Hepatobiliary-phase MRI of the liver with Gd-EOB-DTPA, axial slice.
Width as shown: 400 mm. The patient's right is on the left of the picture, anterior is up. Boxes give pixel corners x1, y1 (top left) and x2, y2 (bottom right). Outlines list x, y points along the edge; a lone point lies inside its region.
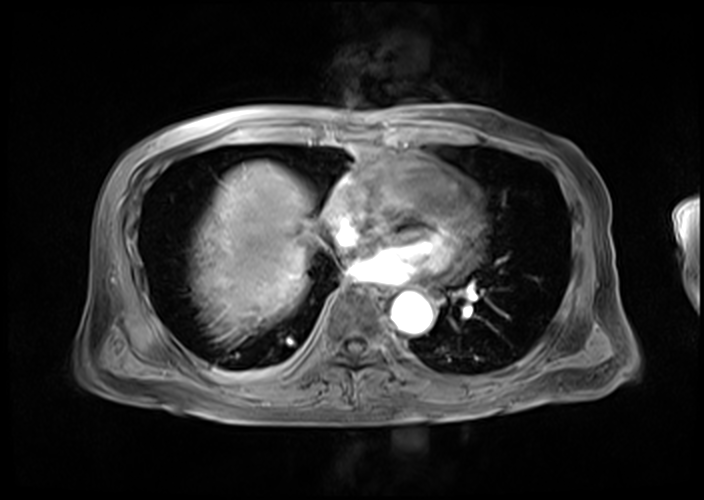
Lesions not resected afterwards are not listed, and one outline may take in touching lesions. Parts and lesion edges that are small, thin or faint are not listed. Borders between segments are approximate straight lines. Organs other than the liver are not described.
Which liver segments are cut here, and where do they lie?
Segment 7 occupies outline 292,286 305,286 305,291 299,296 295,307 285,317 276,319 271,325 253,333 232,333 220,329 212,323 196,299. Segment 8 lies at outline 248,162 275,162 293,172 309,192 307,285 194,299 190,283 192,236 220,180 236,166. The focal liver lesion is seen at outline 268,168 281,172 293,188 301,208 299,279 293,284 289,297 273,307 212,299 208,297 206,284 226,263 224,204 248,178, in segment 8 with extension into segment 7, 83 mm across on this slice.